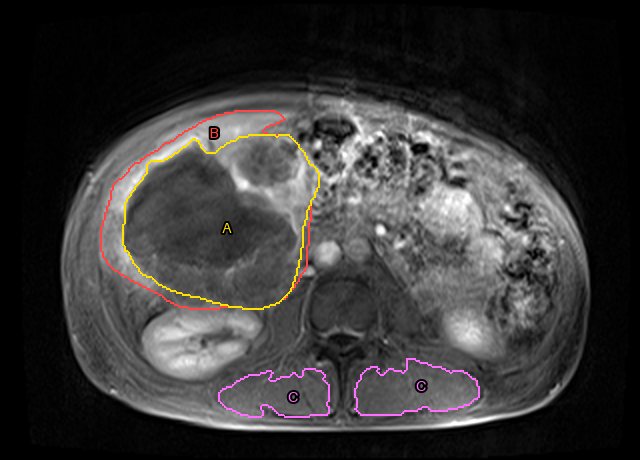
Hepatobiliary-phase MRI of the liver with Gd-EOB-DTPA, transverse slice, with regions outlined and lettered.
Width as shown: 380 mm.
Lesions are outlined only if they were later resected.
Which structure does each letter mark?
A: liver lesion (later resected)
B: liver
C: paraspinal muscle group